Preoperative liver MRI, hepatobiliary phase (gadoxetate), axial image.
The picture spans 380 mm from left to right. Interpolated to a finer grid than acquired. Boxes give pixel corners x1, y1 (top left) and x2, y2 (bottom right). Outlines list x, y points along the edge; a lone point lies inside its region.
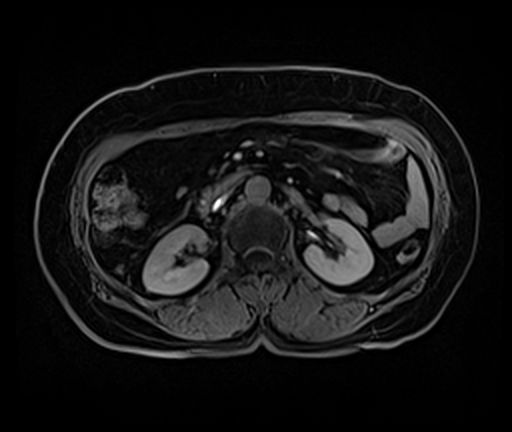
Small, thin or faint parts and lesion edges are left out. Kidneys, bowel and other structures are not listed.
{"right paraspinal muscle group": "outline 236,286 251,288 255,292 255,301 247,308 247,327 227,337 186,337 158,319 158,312 166,308 195,310 202,298 224,288 231,292 236,304 241,304", "left paraspinal muscle group": "outline 272,284 285,286 279,298 282,302 288,299 292,286 301,284 338,302 361,302 365,304 365,311 361,319 343,333 329,337 298,335 280,329 272,321 272,306 264,297 266,288"}